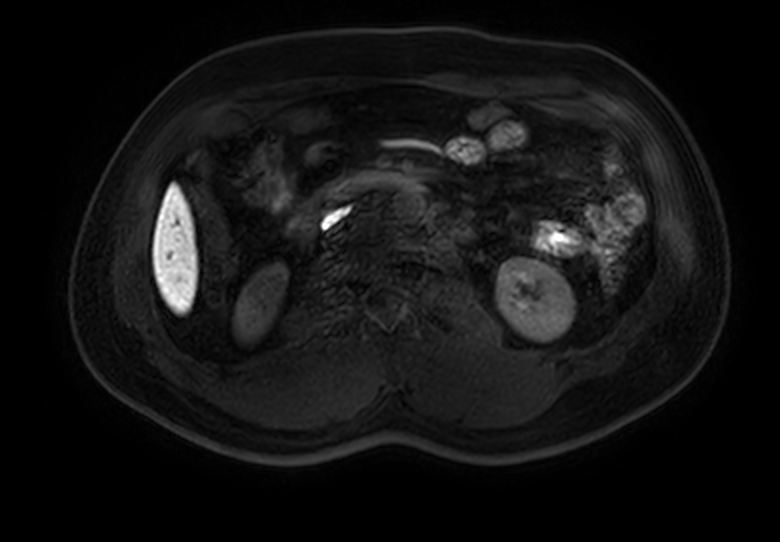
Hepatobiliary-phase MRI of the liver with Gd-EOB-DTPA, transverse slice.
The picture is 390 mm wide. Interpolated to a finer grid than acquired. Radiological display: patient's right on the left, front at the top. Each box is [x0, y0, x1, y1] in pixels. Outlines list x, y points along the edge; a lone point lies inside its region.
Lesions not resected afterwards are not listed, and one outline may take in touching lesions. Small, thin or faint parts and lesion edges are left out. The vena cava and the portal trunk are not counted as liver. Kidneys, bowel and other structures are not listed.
{"liver": "[152, 180, 199, 317]", "right paraspinal muscle group (erector spinae)": "[208, 336, 383, 427]", "left paraspinal muscle group (erector spinae)": "[402, 330, 557, 427]"}
No lesion that was later resected is cut by this slice.